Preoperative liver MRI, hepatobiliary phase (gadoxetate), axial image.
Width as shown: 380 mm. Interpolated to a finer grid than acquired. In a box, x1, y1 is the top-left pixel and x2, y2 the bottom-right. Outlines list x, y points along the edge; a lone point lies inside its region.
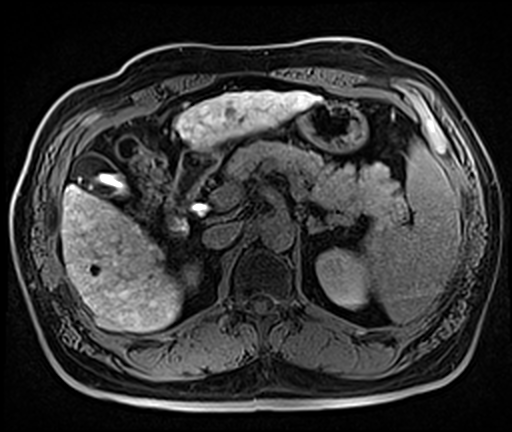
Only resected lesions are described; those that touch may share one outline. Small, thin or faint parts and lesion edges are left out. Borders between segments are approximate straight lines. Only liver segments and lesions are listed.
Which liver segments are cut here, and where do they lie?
Segment III lies at outline 262,90 299,90 309,92 319,99 275,125 226,137 209,147 194,147 180,135 176,127 178,118 186,110 204,100 232,92. Segment V occupies outline 68,186 79,188 82,192 113,206 129,218 141,230 147,241 157,248 157,257 68,273 62,247 64,192. Segment VI: outline 154,258 157,258 161,271 171,280 179,294 179,309 175,317 167,325 149,331 108,329 98,325 96,314 80,295 70,279 70,274. The liver lesion is seen at outline 228,108 233,108 235,110 235,115 233,117 228,117 226,115 226,110, located in segment III, 8 mm across on this slice, hypointense relative to the liver.